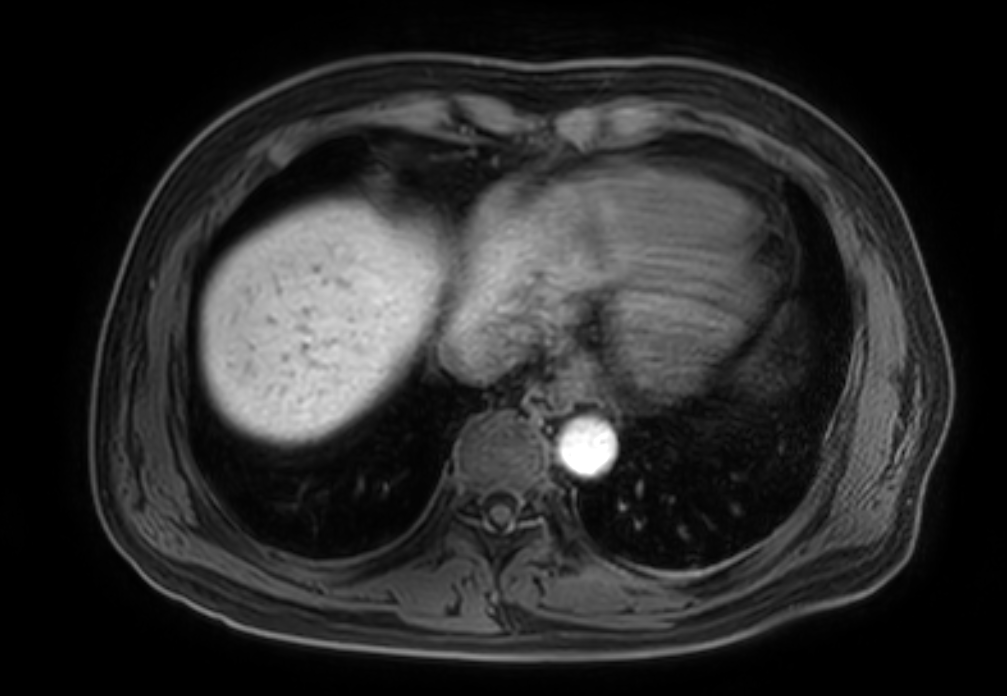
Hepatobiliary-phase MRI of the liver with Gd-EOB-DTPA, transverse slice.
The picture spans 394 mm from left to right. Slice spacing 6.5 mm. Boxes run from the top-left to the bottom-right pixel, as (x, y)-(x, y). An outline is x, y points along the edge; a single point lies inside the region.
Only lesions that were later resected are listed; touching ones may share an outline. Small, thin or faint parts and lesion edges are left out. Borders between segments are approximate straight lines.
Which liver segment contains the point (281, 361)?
Segment VIII.
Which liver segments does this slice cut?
Segments II, IV and VIII.
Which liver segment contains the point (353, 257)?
Segment IV.